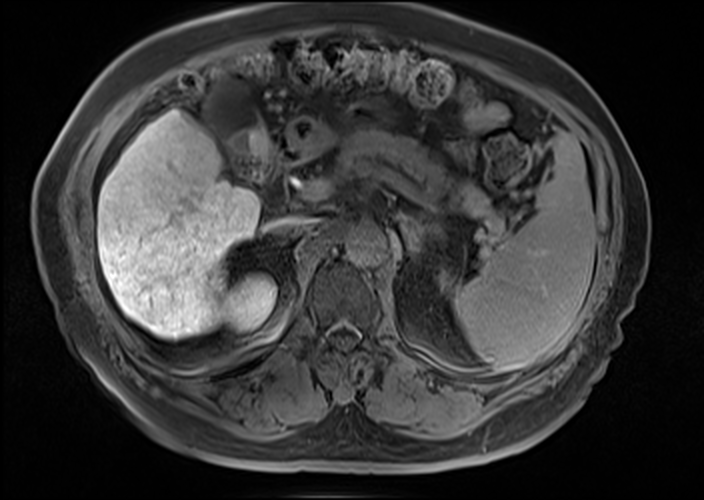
Hepatobiliary-phase MRI of the liver with Gd-EOB-DTPA, axial slice.
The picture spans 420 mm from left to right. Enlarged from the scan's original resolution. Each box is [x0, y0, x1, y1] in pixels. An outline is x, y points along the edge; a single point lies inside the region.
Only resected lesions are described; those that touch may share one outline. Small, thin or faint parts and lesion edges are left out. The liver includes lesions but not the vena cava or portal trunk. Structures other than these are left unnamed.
{"liver": "outline 168,110 187,114 217,146 216,182 223,178 234,186 253,190 259,200 253,237 230,245 225,259 207,280 219,308 219,323 209,333 175,341 158,337 120,309 102,273 98,247 98,202 106,176 120,163 126,146", "spleen": "outline 562,136 573,138 583,156 593,218 593,251 583,293 545,345 523,359 494,363 476,353 456,311 456,296 484,273 504,242 538,215 538,198 552,177"}